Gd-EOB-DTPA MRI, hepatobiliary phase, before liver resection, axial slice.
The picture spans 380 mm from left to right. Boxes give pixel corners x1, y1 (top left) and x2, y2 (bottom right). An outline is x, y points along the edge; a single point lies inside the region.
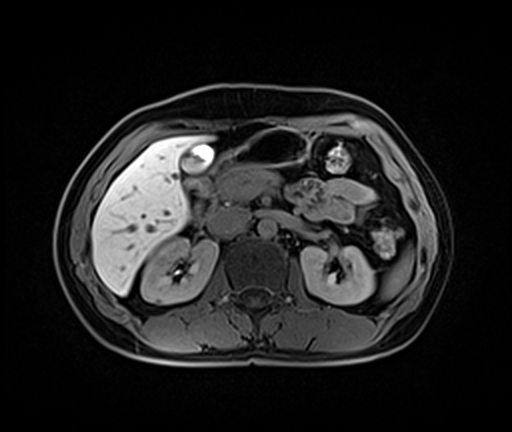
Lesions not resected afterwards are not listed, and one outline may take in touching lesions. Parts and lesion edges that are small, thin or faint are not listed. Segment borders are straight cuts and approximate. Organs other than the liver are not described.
Segment V lies at (147, 191). Segment VI: (119, 247).
No resected lesion lies on this slice.